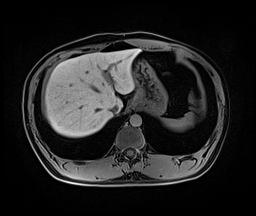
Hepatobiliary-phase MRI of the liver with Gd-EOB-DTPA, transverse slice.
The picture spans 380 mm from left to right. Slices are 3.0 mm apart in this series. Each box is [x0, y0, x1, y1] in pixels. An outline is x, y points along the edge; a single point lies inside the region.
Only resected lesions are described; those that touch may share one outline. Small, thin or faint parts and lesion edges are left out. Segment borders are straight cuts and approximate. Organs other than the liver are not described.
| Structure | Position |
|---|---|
| S1 | outline 115,97 118,97 122,102 122,106 121,107 121,108 120,108 119,109 118,106 114,104 114,103 113,102 113,100 |
| S2 | outline 129,49 139,50 131,60 129,68 130,75 133,82 133,87 127,93 121,93 115,88 114,80 110,72 106,53 |
| S4 | outline 97,52 105,53 109,69 106,69 104,74 106,78 114,86 115,96 112,100 92,85 75,75 60,64 66,60 85,54 |
| S7 | outline 98,109 109,109 112,115 99,129 81,136 69,136 58,132 52,126 47,117 47,112 |
| S8 | outline 59,64 110,99 113,103 113,106 111,108 64,109 47,111 45,103 47,84 52,72 |
No resected lesion lies on this slice.